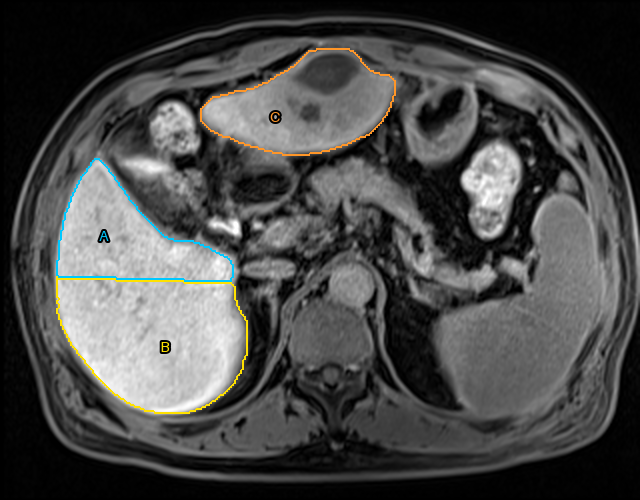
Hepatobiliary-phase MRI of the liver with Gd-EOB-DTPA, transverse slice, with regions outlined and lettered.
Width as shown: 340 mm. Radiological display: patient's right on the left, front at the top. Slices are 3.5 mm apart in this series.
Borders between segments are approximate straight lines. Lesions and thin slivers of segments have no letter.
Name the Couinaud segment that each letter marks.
A: segment V
B: segment VI
C: segment III